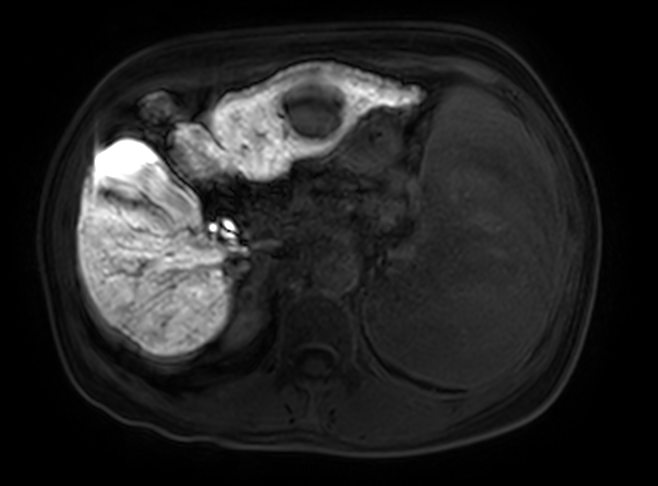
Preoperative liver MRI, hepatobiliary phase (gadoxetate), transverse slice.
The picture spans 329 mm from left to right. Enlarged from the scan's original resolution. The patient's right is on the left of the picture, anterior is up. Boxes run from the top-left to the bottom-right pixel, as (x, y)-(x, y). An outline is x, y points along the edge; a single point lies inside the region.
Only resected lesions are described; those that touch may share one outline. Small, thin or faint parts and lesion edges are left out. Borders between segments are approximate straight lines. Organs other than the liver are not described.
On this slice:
- Segment III: outline (312, 62) (339, 62) (415, 84) (425, 101) (368, 109) (353, 127) (346, 125) (343, 135) (323, 153) (290, 157) (287, 167) (269, 179) (244, 175) (214, 137) (216, 104) (228, 94) (261, 86) (274, 74)
- Segment IV: outline (178, 122) (197, 124) (213, 134) (233, 164) (233, 173) (198, 177) (184, 171) (172, 153) (172, 124)
- Segment V: outline (90, 188) (151, 210) (168, 228) (211, 244) (221, 255) (82, 279) (80, 216) (86, 203) (84, 194)
- Segment VI: outline (220, 256) (229, 282) (225, 321) (207, 343) (179, 353) (144, 349) (126, 339) (100, 315) (82, 283)
- Liver lesion: outline (298, 78) (327, 78) (343, 92) (345, 123) (337, 133) (312, 139) (292, 127) (282, 109) (282, 92); in segment III; longest diameter 35 mm here; darker than the surrounding parenchyma